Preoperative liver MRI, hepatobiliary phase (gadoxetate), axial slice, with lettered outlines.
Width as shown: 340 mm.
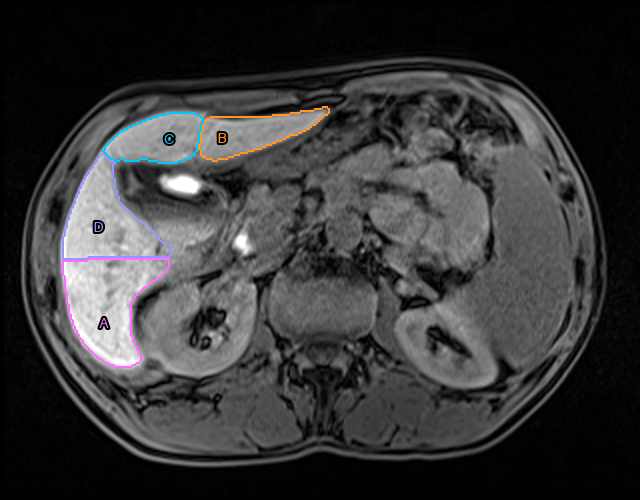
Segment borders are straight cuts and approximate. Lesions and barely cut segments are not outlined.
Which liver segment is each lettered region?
A: segment VI (right posterior section, inferior)
B: segment III (left lateral section, inferior)
C: segment IV (left medial section)
D: segment V (right anterior section, inferior)